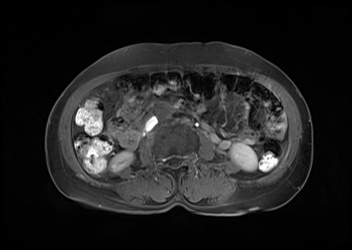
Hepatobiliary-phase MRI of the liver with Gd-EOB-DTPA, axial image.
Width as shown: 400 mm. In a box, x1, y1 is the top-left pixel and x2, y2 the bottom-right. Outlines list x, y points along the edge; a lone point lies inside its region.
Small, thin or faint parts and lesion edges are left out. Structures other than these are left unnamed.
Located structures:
- Right paraspinal muscle group: outline 147,176 160,181 164,179 170,179 172,181 171,191 165,198 165,200 155,200 151,196 145,195 143,201 135,201 125,198 122,195 120,192 120,186 125,181
- Left paraspinal muscle group: outline 214,170 236,180 235,191 227,198 221,200 208,200 205,197 199,200 191,200 186,195 186,176 188,173 193,173 195,176 198,177 201,173 212,172